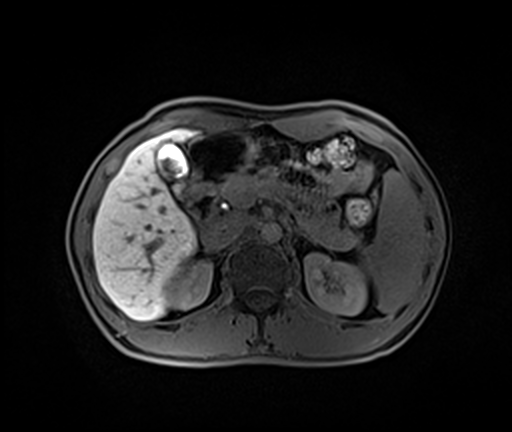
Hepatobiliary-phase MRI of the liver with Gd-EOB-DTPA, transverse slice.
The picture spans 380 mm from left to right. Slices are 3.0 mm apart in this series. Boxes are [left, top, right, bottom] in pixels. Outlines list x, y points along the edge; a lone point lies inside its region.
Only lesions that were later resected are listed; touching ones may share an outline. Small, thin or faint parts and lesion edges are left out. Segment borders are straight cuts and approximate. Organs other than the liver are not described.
{"segment 4": "outline 172,130 187,130 188,132 191,132 191,135 188,135 185,139 180,139 179,141 176,141 171,137 162,137 164,134 167,134", "segment 5": "outline 144,142 155,144 155,173 165,184 175,205 185,214 191,229 94,231 96,216 110,182 122,169 130,152", "segment 6": "outline 190,230 195,238 193,249 179,260 173,273 163,284 163,313 153,319 134,319 122,311 98,279 94,259 94,232"}
No lesion that was later resected is cut by this slice.